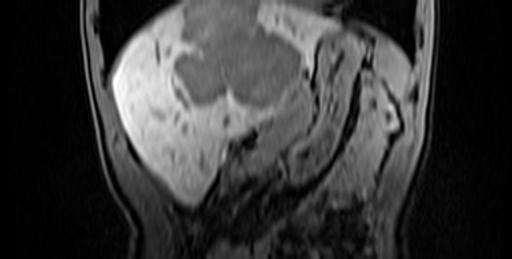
Gadoxetic acid (Gd-EOB-DTPA) enhanced liver MRI, hepatobiliary phase, coronal reformatted image.
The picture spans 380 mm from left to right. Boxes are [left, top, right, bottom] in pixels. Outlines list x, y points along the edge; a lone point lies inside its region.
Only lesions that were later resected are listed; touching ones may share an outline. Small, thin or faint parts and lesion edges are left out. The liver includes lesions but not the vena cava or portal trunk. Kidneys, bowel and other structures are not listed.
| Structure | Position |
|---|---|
| liver | [114, 0, 337, 201] |
| spleen | [372, 40, 409, 100] |
| hepatic lesion | [174, 0, 303, 112]; longest diameter 100 mm here; darker than the surrounding parenchyma |